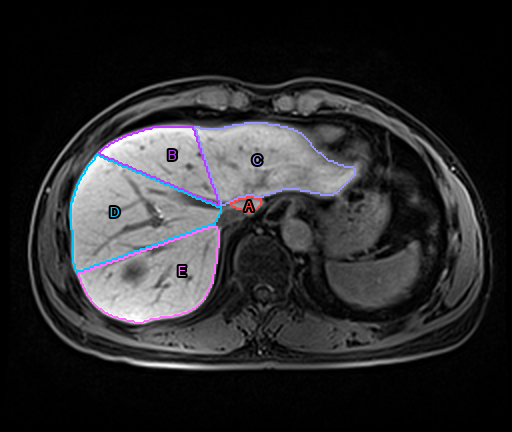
Hepatobiliary-phase MRI of the liver with Gd-EOB-DTPA, axial slice, with regions outlined and lettered.
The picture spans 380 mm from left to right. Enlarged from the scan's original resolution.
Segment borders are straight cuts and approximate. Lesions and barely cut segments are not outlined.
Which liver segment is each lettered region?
A: segment I (caudate lobe)
B: segment IV (left medial section)
C: segment II (left lateral section, superior)
D: segment VIII (right anterior section, superior)
E: segment VII (right posterior section, superior)